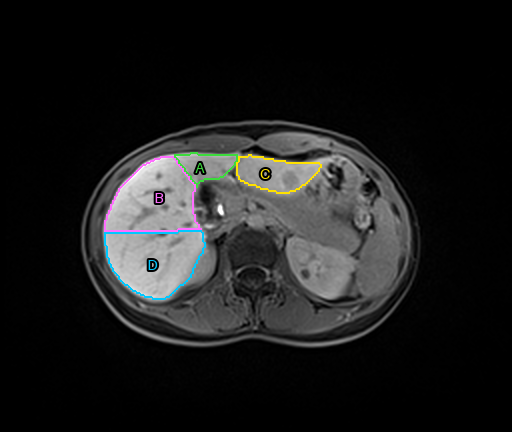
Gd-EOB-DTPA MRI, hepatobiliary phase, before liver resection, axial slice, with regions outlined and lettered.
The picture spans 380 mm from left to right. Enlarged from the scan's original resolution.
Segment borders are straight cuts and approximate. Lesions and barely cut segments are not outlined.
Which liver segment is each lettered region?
A: segment IV (left medial section)
B: segment V (right anterior section, inferior)
C: segment III (left lateral section, inferior)
D: segment VI (right posterior section, inferior)